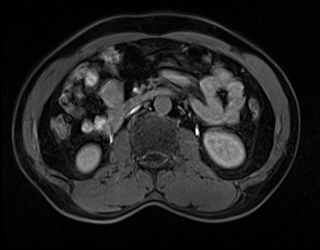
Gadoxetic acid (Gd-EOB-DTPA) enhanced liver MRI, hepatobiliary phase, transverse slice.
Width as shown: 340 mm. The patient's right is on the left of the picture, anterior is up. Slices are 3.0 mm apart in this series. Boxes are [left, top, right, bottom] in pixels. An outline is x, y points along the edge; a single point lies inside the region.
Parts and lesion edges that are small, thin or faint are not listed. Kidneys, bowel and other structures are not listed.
The right paraspinal musculature lies at [73, 165, 152, 210]. The left paraspinal musculature is seen at [158, 168, 236, 210].